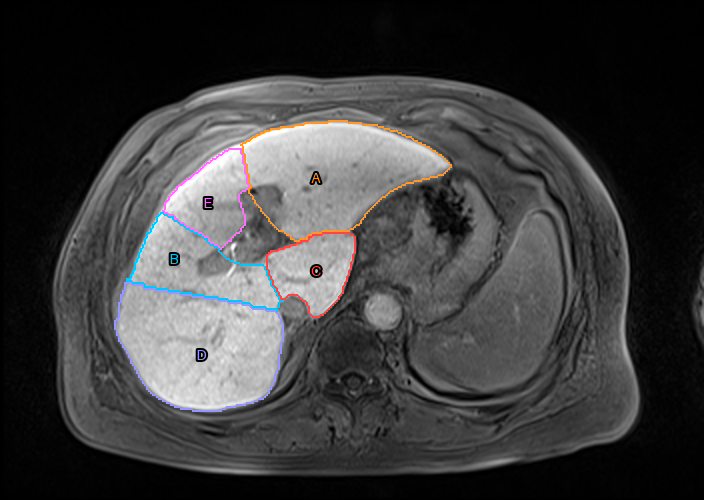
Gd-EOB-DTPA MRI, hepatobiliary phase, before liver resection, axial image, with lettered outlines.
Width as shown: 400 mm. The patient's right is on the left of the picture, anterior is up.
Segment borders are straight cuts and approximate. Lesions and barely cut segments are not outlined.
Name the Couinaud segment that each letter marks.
A: segment III
B: segment V
C: segment I
D: segment VI
E: segment IV